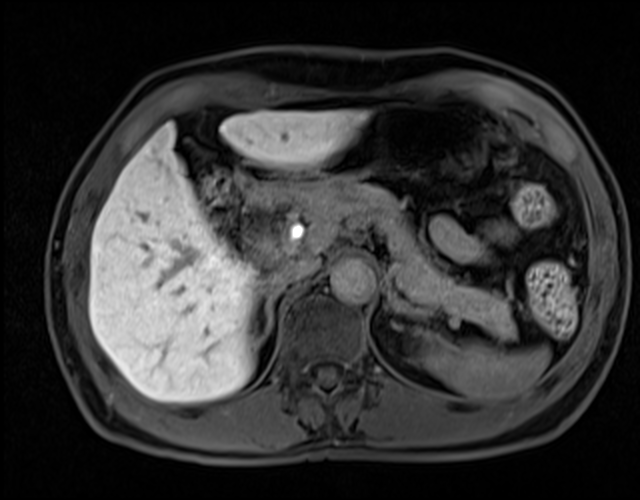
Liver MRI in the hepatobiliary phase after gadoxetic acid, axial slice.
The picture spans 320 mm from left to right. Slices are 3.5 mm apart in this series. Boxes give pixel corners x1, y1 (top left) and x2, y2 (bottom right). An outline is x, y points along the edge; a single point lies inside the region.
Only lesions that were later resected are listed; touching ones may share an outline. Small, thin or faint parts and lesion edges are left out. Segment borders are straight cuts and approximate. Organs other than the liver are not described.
Segment 3: outline 352,106 371,110 371,121 359,132 357,145 351,151 323,163 256,163 232,151 218,133 226,116 248,108 337,110. Segment 5 is seen at outline 170,120 177,124 177,147 173,151 181,156 211,227 251,272 249,279 88,279 90,248 106,198 124,166 154,130. Segment 6 lies at outline 88,280 249,280 251,301 245,343 253,358 251,379 237,393 217,401 172,403 144,395 116,369 94,337 88,319.